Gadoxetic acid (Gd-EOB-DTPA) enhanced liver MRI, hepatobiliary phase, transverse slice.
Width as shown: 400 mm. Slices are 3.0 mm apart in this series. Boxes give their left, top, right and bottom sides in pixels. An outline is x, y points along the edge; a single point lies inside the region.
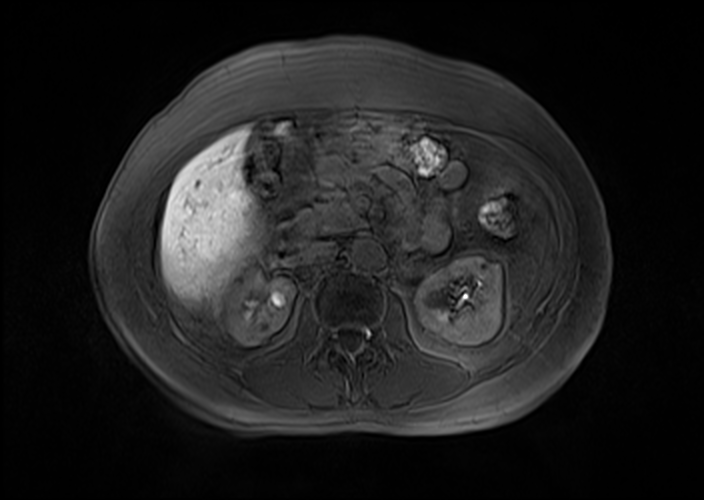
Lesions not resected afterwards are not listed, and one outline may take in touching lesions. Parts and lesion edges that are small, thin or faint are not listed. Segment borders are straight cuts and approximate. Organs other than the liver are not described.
Couinaud segment V is seen at left=164, top=130, right=251, bottom=241. Couinaud segment VI: outline (162, 216) (247, 242) (245, 253) (203, 297) (184, 297) (166, 283) (160, 265).
This slice passes through no resected lesion.